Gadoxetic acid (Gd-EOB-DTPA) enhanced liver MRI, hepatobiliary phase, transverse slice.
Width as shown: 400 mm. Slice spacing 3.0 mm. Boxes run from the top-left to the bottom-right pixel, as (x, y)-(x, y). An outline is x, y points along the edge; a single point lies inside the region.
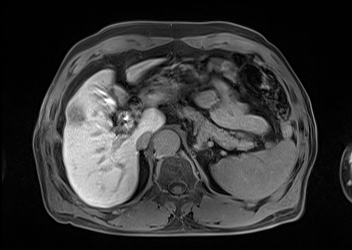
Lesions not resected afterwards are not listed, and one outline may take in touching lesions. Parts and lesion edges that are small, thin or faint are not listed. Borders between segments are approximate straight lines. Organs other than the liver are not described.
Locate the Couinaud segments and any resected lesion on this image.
Segment I lies at (152, 119). Segment III lies at (133, 73). Segment IV lies at (105, 78). Segment V lies at (87, 133). Segment VI: (104, 180). The liver lesion lies at (67, 101)-(85, 127), in segment V, measuring 31 mm on this slice, hypointense relative to the liver.